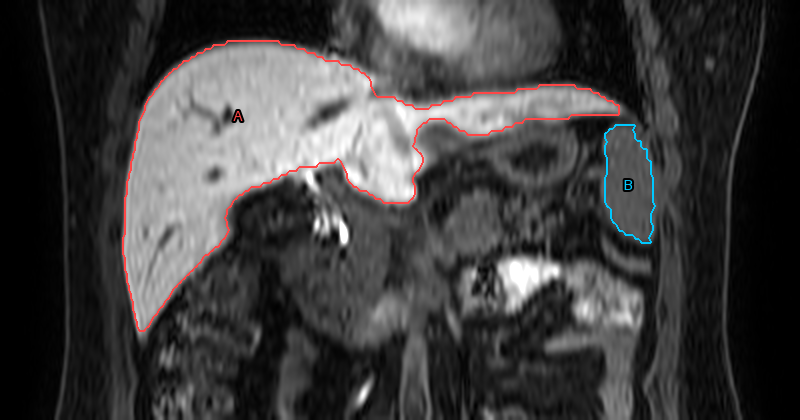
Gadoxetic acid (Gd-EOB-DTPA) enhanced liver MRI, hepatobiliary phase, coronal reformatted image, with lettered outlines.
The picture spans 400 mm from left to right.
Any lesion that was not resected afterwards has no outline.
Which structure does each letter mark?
A: liver
B: spleen